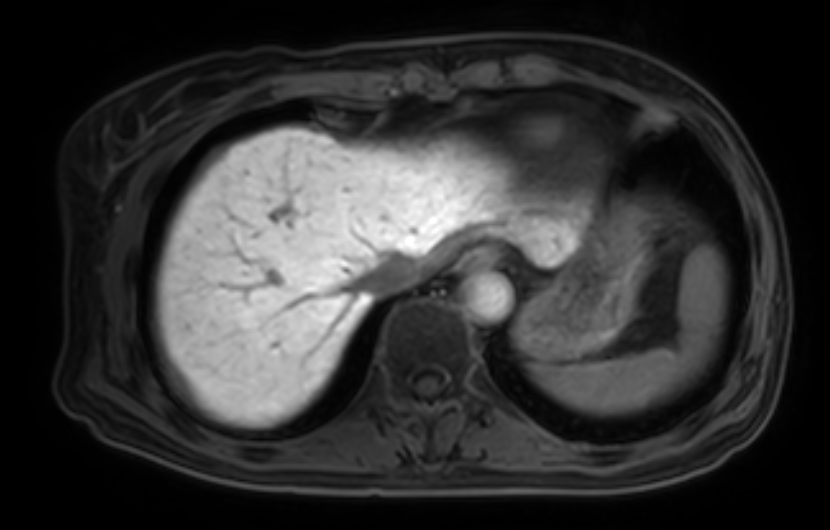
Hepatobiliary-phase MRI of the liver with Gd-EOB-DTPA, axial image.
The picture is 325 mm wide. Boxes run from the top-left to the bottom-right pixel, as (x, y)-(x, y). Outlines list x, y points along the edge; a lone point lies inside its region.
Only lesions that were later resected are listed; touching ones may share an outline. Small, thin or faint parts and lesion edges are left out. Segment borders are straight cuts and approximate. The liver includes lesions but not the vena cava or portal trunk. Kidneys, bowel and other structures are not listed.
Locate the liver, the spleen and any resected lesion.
Liver: outline (280, 128) (304, 129) (349, 146) (402, 152) (457, 148) (499, 171) (506, 198) (517, 212) (575, 216) (575, 244) (559, 261) (542, 264) (501, 222) (490, 221) (458, 228) (425, 251) (379, 254) (349, 284) (367, 303) (312, 396) (293, 413) (267, 425) (224, 420) (201, 405) (168, 353) (159, 317) (162, 261) (174, 220) (207, 170) (235, 145). Spleen: outline (704, 246) (722, 252) (727, 306) (714, 358) (682, 392) (628, 415) (587, 414) (555, 401) (526, 373) (531, 360) (594, 364) (625, 361) (653, 349) (675, 349) (680, 344) (684, 271) (691, 253).
This slice passes through no resected lesion.